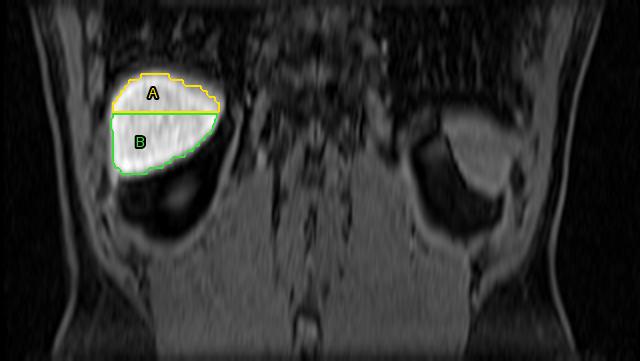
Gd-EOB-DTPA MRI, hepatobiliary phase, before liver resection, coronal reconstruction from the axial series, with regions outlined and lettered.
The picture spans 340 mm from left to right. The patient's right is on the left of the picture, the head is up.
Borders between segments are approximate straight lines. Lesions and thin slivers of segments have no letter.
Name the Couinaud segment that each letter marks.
A: Couinaud segment VII
B: Couinaud segment VI